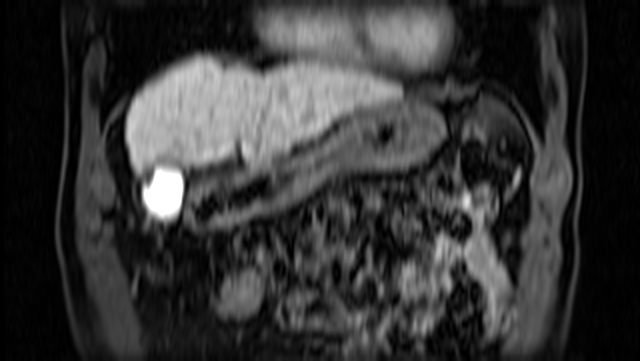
Gadoxetic acid (Gd-EOB-DTPA) enhanced liver MRI, hepatobiliary phase, coronal reformatted image.
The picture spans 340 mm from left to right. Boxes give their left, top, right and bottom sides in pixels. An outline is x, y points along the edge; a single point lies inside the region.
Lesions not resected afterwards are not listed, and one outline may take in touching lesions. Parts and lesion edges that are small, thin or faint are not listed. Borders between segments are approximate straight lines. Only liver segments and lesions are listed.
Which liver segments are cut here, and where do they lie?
S2 is seen at (306, 92). S3 lies at (266, 140). S4 is seen at (198, 111).